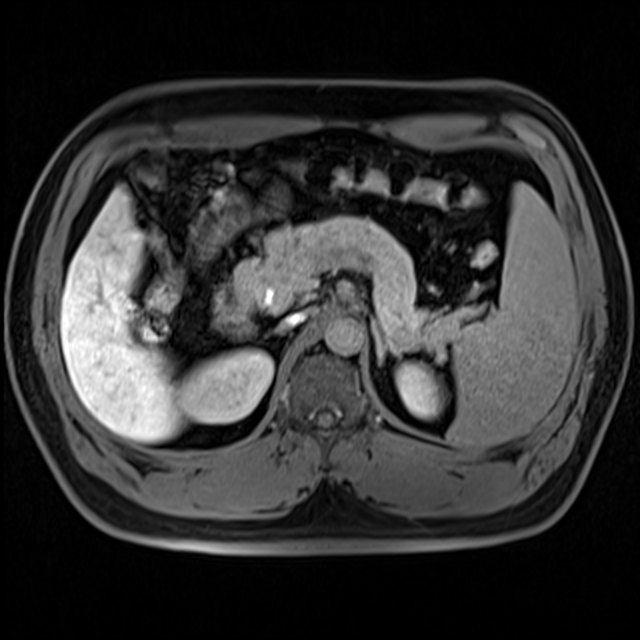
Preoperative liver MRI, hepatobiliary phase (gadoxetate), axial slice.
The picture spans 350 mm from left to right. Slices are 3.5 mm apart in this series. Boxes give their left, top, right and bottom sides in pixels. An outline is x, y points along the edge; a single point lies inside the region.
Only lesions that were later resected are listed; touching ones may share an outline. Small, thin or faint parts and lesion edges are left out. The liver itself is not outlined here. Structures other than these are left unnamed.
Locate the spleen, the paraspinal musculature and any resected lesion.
The spleen is seen at left=448, top=184, right=575, bottom=445. The right paraspinal musculature lies at left=138, top=440, right=319, bottom=519. Left paraspinal musculature: left=336, top=436, right=525, bottom=517.